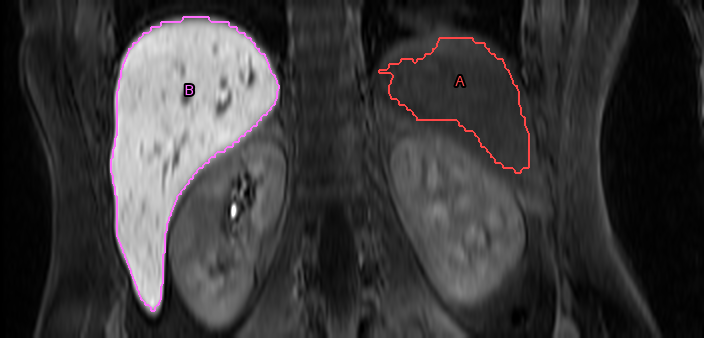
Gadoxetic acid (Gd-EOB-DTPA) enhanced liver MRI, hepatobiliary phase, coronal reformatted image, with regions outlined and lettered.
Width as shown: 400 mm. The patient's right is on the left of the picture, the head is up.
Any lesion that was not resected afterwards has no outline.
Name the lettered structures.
A: spleen
B: liver